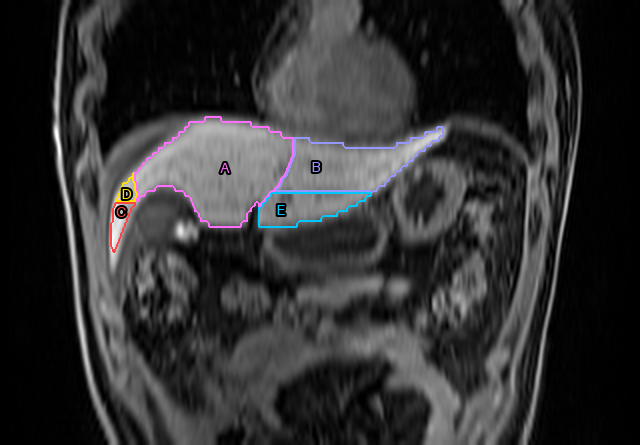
Liver MRI in the hepatobiliary phase after gadoxetic acid, coronal reformatted image, with regions outlined and lettered.
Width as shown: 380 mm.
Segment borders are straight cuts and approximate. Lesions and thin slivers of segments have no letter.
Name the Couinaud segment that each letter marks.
A: segment 4
B: segment 2
C: segment 5
D: segment 8
E: segment 3